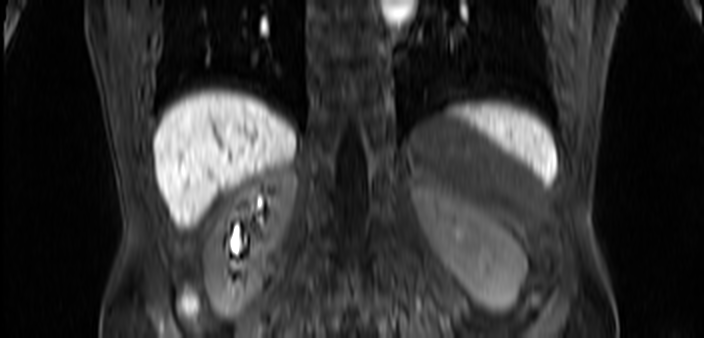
Liver MRI in the hepatobiliary phase after gadoxetic acid, coronal reformat.
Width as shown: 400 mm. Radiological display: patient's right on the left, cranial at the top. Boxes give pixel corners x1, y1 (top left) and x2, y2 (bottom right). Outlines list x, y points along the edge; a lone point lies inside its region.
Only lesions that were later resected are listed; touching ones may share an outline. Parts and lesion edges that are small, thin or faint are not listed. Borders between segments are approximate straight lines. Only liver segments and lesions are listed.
Segment 2 is seen at (475, 110). Segment 3 is seen at (531, 142). Segment 6 is seen at (194, 159). Segment 7 lies at (214, 105).
No lesion that was later resected is cut by this slice.